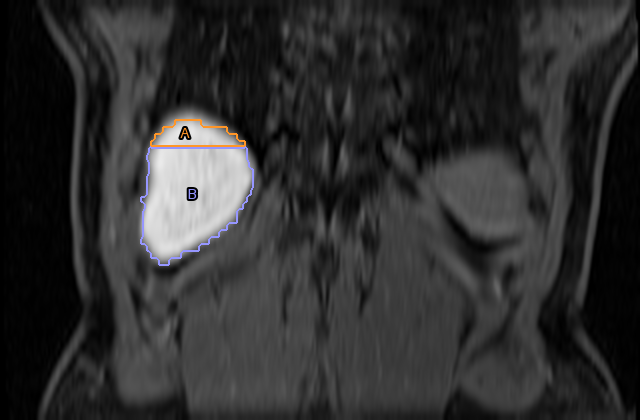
Gd-EOB-DTPA MRI, hepatobiliary phase, before liver resection, coronal reformat, with regions outlined and lettered.
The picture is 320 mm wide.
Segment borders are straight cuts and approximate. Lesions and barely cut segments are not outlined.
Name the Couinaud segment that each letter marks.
A: S7
B: S6